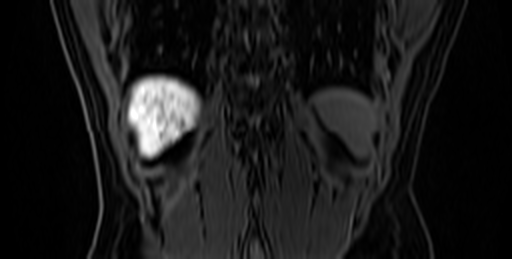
Gadoxetic acid (Gd-EOB-DTPA) enhanced liver MRI, hepatobiliary phase, coronal reformat.
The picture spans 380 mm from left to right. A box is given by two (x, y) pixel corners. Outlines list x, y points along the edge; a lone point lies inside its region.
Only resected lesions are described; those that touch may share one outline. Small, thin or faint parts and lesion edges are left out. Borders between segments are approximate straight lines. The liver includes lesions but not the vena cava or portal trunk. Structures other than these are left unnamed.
Liver: (130, 78)-(197, 155). The spleen occupies (322, 95)-(369, 155).
This slice passes through no resected lesion.